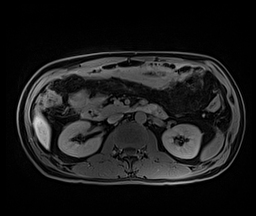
Liver MRI in the hepatobiliary phase after gadoxetic acid, axial slice.
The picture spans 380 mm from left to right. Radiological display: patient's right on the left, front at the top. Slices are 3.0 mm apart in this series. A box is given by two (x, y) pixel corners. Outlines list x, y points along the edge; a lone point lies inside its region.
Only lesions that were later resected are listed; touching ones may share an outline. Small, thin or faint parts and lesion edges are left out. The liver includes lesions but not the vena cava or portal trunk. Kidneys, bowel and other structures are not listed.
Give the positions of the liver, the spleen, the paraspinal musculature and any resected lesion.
Liver: outline (36, 114) (39, 114) (42, 117) (49, 128) (48, 148) (46, 148) (43, 145) (36, 133) (34, 125) (34, 119). The spleen lies at outline (218, 135) (223, 136) (222, 145) (213, 156) (205, 160) (202, 160) (201, 155) (204, 149) (207, 146) (208, 146) (216, 137) (216, 136). The right paraspinal musculature occupies outline (111, 159) (121, 161) (122, 163) (123, 161) (126, 162) (126, 175) (122, 177) (118, 175) (117, 178) (95, 177) (81, 175) (73, 172) (71, 169) (73, 166) (81, 163) (101, 163). The left paraspinal musculature is seen at outline (143, 159) (152, 160) (156, 163) (172, 164) (174, 167) (177, 165) (184, 165) (190, 170) (190, 173) (180, 177) (147, 178) (144, 175) (142, 177) (140, 177) (136, 175) (139, 170) (134, 170) (133, 165) (135, 162) (141, 161).
This slice passes through no resected lesion.